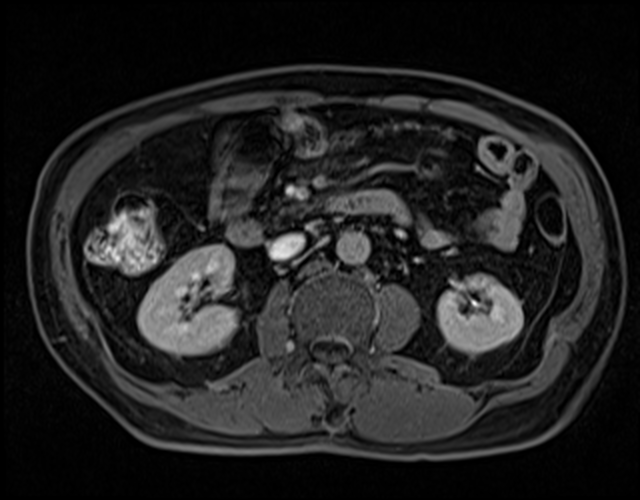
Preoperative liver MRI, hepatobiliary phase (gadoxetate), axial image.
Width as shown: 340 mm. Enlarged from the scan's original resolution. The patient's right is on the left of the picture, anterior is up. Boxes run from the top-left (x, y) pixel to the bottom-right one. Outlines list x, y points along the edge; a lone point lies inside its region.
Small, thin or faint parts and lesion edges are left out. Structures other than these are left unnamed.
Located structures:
- Right back muscle group (paraspinal): (178, 376) to (325, 435)
- Left back muscle group (paraspinal): (340, 380) to (477, 437)